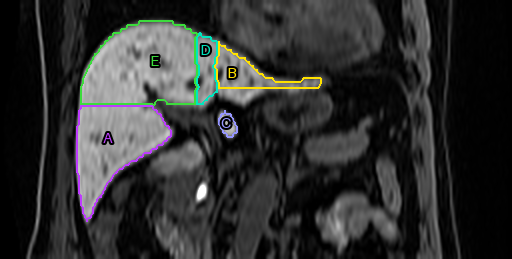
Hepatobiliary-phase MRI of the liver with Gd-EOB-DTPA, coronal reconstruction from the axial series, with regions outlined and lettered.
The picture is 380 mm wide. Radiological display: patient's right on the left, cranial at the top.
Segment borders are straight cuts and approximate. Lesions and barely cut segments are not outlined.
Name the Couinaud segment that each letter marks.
A: segment 5
B: segment 2
C: segment 1
D: segment 4
E: segment 8